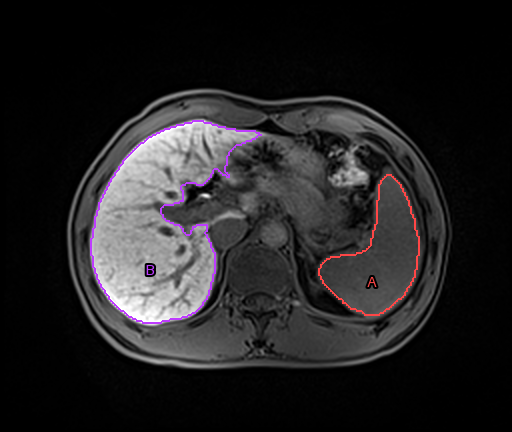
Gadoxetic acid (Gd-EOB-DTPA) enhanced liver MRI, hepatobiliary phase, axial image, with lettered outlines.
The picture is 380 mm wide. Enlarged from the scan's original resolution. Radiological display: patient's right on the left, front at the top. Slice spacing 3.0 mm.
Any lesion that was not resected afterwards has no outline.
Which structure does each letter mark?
A: spleen
B: liver